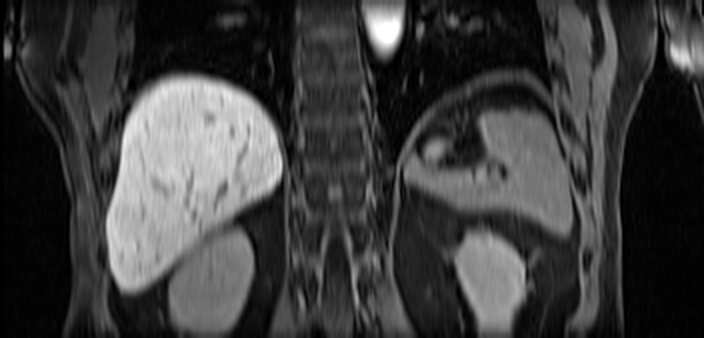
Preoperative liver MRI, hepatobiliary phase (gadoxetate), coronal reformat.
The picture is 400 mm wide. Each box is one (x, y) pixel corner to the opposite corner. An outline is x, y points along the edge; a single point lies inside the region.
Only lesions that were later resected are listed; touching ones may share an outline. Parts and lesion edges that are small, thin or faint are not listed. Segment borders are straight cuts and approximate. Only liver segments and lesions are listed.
Located structures:
- S6: outline 123,137 277,137 281,178 260,200 249,200 246,205 241,205 222,226 207,226 195,246 187,247 147,289 118,289 108,267 106,212 118,178
- S7: outline 169,74 210,74 213,79 222,79 225,85 235,85 243,95 252,95 263,107 277,128 277,136 124,136 128,112 134,109 145,90 154,90